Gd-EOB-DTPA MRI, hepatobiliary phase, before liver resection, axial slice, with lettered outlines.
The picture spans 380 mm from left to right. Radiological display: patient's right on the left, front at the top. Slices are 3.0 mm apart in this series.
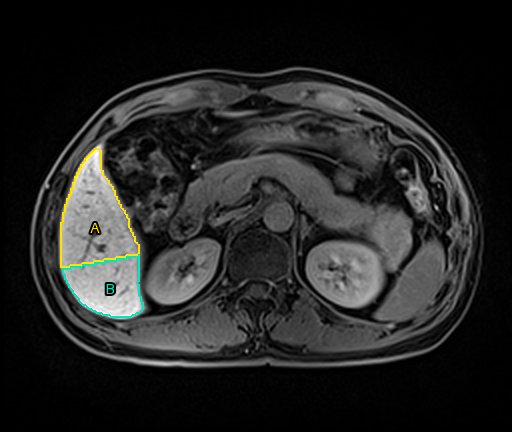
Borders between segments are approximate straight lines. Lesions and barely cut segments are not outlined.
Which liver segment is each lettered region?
A: segment 5
B: segment 6